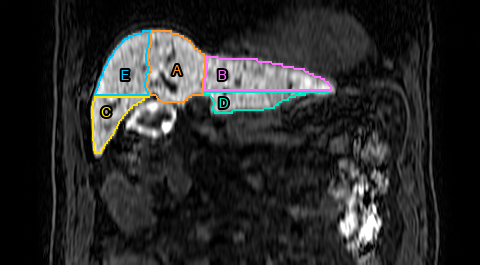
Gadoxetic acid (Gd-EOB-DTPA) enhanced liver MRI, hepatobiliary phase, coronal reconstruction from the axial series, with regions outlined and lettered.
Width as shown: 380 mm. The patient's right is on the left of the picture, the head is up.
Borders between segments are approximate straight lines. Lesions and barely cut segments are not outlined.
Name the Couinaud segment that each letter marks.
A: segment 4
B: segment 2
C: segment 5
D: segment 3
E: segment 8